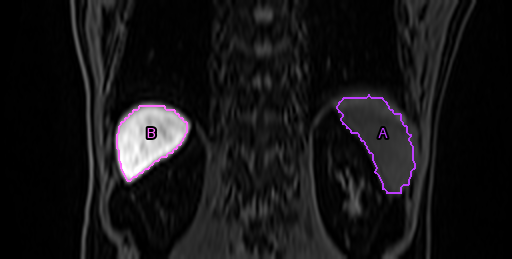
Gadoxetic acid (Gd-EOB-DTPA) enhanced liver MRI, hepatobiliary phase, coronal reformat, with regions outlined and lettered.
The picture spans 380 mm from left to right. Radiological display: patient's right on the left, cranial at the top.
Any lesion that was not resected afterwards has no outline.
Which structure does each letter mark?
A: spleen
B: liver